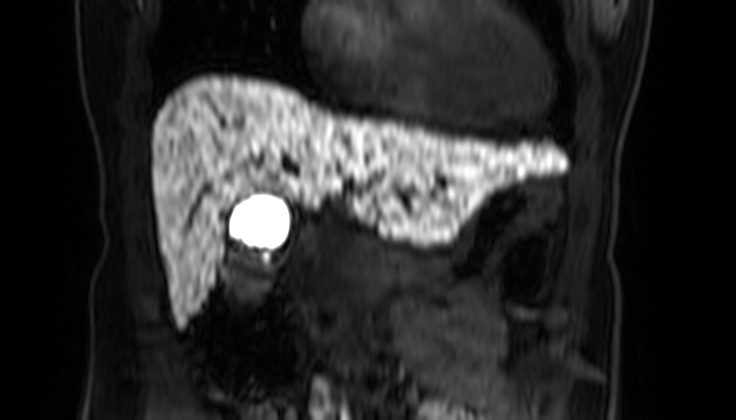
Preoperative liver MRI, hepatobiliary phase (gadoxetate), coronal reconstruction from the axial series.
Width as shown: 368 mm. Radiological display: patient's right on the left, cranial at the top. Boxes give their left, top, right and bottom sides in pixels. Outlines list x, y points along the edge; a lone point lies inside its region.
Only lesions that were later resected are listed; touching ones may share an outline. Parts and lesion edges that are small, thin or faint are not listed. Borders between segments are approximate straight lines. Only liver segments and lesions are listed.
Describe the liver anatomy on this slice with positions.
Couinaud segment II is seen at (361, 145). Couinaud segment III lies at (433, 207). Couinaud segment IV lies at (294, 155). Couinaud segment V lies at (191, 215). Couinaud segment VIII is seen at (203, 135).
No lesion that was later resected is cut by this slice.